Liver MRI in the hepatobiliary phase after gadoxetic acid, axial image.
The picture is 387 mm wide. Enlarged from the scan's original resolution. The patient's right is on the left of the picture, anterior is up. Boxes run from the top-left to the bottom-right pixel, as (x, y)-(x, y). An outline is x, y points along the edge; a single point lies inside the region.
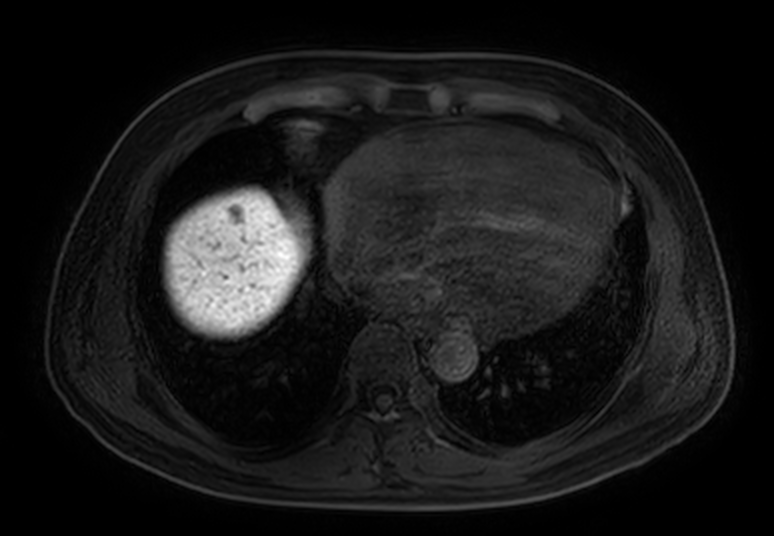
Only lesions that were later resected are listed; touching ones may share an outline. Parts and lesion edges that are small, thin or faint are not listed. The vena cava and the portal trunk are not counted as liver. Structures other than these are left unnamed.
The liver is seen at outline (242, 182) (287, 192) (287, 203) (297, 206) (307, 218) (309, 241) (295, 256) (291, 291) (277, 311) (251, 331) (214, 335) (198, 331) (178, 313) (170, 299) (166, 279) (168, 236) (172, 226) (198, 202).
No lesion that was later resected is cut by this slice.